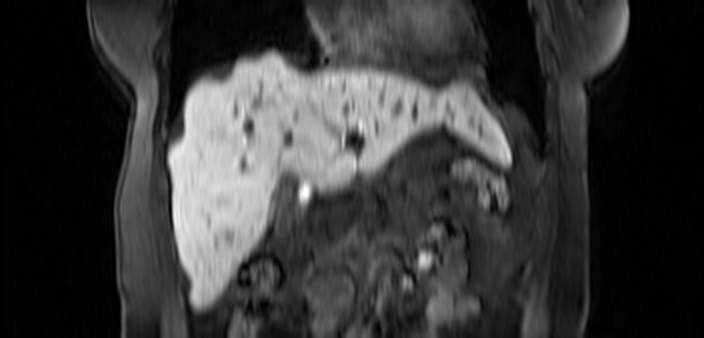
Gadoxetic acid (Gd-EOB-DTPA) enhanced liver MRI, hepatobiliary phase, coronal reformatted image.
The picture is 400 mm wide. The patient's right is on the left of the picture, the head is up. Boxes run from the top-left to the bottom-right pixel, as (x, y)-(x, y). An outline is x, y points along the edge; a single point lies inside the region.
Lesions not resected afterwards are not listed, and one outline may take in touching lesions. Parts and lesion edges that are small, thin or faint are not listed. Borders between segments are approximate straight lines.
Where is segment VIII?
Outline (263, 53) (280, 53) (295, 70) (289, 75) (283, 112) (283, 173) (278, 179) (170, 179) (168, 149) (176, 133) (182, 130) (180, 112) (192, 85) (199, 79) (222, 79) (239, 58) (260, 58).
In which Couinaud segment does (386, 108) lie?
Segment II.
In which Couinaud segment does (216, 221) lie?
Segment V.
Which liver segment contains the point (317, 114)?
Segment IV.
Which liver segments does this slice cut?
Segments II, III, IV, V and VIII.